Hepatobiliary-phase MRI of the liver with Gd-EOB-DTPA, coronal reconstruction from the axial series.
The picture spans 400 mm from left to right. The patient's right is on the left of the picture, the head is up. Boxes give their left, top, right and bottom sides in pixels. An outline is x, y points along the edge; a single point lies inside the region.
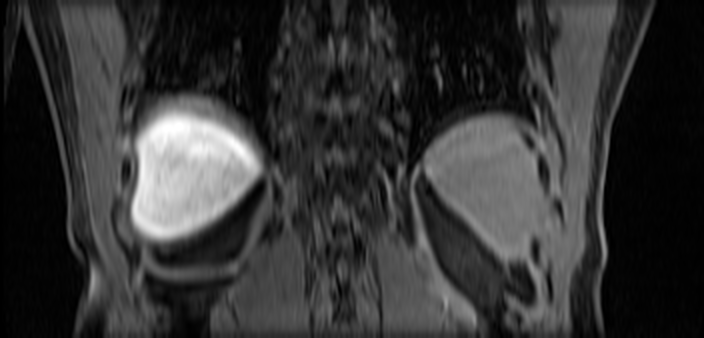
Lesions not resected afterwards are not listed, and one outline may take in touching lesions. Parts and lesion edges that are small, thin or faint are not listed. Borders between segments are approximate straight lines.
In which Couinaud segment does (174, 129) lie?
Couinaud segment VII.
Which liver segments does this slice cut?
Couinaud segments VI and VII.
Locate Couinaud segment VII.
Outline (161, 106) (200, 106) (207, 116) (216, 116) (218, 121) (228, 121) (239, 132) (248, 132) (255, 143) (255, 152) (135, 153) (134, 138) (144, 122) (152, 120) (152, 112).
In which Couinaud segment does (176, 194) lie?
Couinaud segment VI.